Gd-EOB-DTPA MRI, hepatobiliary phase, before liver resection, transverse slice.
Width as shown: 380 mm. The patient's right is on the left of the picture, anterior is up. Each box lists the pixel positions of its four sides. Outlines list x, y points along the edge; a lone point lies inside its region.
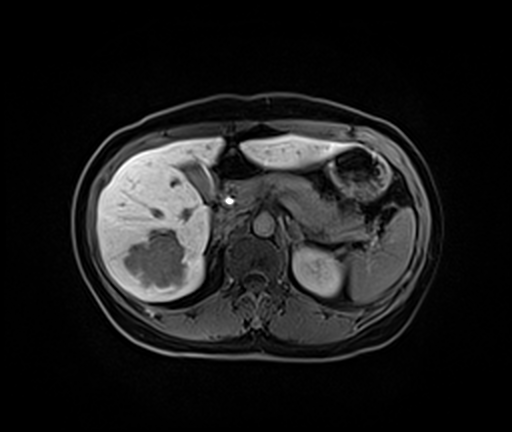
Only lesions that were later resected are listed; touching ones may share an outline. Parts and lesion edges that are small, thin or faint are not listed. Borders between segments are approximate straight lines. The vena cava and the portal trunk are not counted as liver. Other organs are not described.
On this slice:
- Liver: left=98, top=138, right=223, bottom=301 and left=240, top=134, right=345, bottom=167
- Spleen: outline (404, 208) (411, 210) (413, 235) (409, 257) (403, 269) (383, 291) (371, 299) (352, 299) (348, 291) (350, 262) (377, 254) (392, 222)
- Right paraspinal muscle group (erector spinae): left=162, top=298, right=251, bottom=335
- Left paraspinal muscle group (erector spinae): left=262, top=300, right=349, bottom=341
- Liver lesion: left=120, top=226, right=193, bottom=291; located in S6; 56 mm across on this slice; hypointense to the surrounding liver